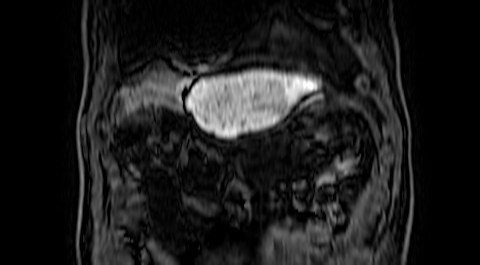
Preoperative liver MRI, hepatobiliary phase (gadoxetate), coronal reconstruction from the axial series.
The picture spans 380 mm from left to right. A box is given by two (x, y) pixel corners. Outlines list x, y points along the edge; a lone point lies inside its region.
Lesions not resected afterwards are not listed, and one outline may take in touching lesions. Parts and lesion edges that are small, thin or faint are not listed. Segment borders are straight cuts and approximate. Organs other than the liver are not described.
Segment 2 is seen at outline (259, 68) (280, 73) (302, 73) (303, 76) (315, 78) (317, 85) (313, 90) (195, 90) (196, 83) (202, 78) (233, 76) (234, 73) (258, 71). Segment 3 occupies outline (196, 91) (305, 92) (292, 103) (276, 123) (269, 125) (268, 128) (245, 130) (244, 133) (226, 138) (225, 135) (217, 135) (213, 130) (202, 128) (198, 123) (191, 110).
No resected lesion lies on this slice.